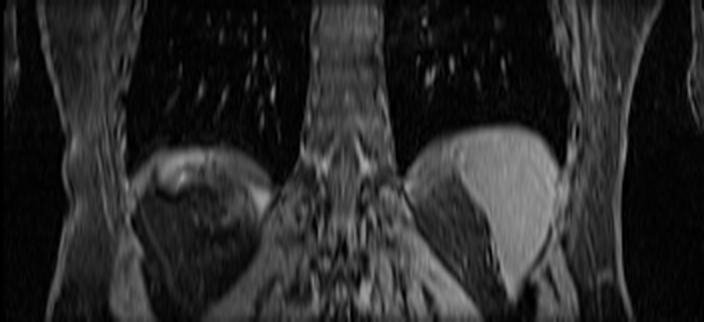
Preoperative liver MRI, hepatobiliary phase (gadoxetate), coronal reconstruction from the axial series.
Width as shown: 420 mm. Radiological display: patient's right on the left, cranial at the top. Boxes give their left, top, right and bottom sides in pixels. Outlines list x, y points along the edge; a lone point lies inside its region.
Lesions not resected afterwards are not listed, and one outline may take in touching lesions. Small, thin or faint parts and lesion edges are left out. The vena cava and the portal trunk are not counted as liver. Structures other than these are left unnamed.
{"spleen": "left=460, top=131, right=547, bottom=271"}
No lesion that was later resected is cut by this slice.